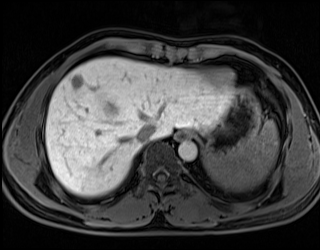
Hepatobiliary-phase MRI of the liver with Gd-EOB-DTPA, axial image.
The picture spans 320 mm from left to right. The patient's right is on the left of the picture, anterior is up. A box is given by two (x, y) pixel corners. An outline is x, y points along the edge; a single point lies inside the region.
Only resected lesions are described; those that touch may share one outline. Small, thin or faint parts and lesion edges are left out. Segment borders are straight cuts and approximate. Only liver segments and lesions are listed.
{"segment I": "(162, 129)", "segment II": "(191, 101)", "segment IV": "(145, 86)", "segment VII": "(88, 167)", "segment VIII": "(86, 105)", "hepatic lesion 1": "(71, 73)-(83, 89); lying in segment VIII; longest diameter 17 mm here; darker than the surrounding parenchyma", "hepatic lesion 2": "(104, 101)-(120, 119); lying in segment VIII; longest diameter 20 mm here; hypointense relative to the liver"}